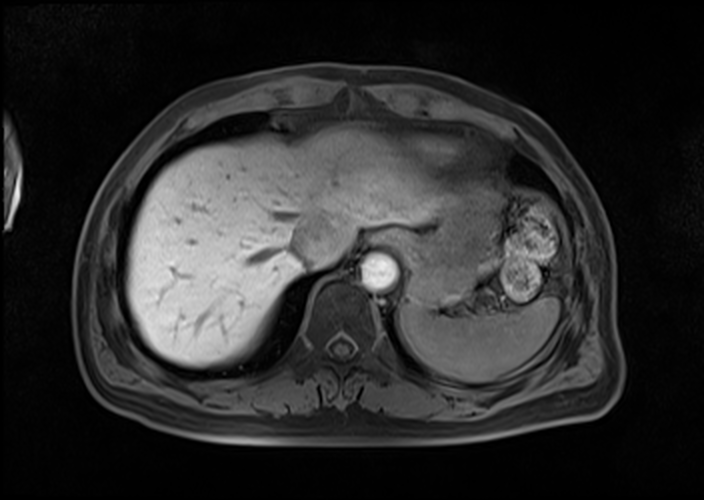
Liver MRI in the hepatobiliary phase after gadoxetic acid, axial slice.
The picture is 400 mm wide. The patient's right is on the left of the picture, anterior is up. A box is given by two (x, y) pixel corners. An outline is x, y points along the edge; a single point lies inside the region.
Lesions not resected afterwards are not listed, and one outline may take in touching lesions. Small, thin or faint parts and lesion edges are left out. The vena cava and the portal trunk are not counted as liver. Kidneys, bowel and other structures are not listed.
Located structures:
- Liver: (128, 128)-(443, 363)
- Spleen: (402, 298)-(557, 377)
- Hepatic lesion: (294, 204)-(355, 259); measuring 39 mm on this slice